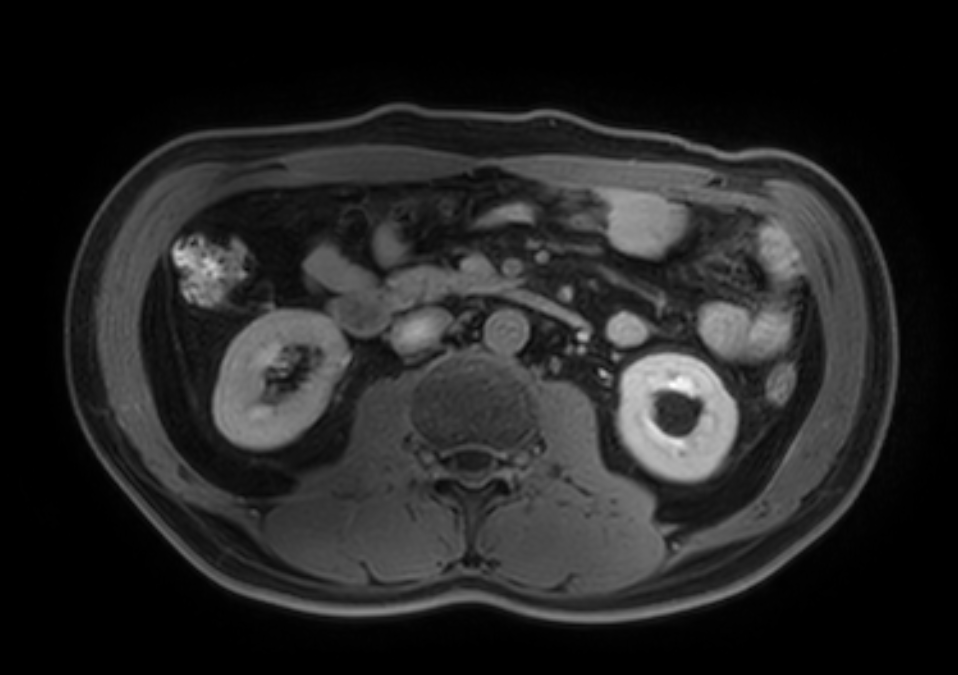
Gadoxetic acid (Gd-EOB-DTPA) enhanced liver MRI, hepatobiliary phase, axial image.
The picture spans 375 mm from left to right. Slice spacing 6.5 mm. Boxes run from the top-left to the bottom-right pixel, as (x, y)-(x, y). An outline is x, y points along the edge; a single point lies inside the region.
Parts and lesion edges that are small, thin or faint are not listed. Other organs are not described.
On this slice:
- Right back muscle group (paraspinal): (264, 488)-(464, 582)
- Left back muscle group (paraspinal): (480, 478)-(665, 592)